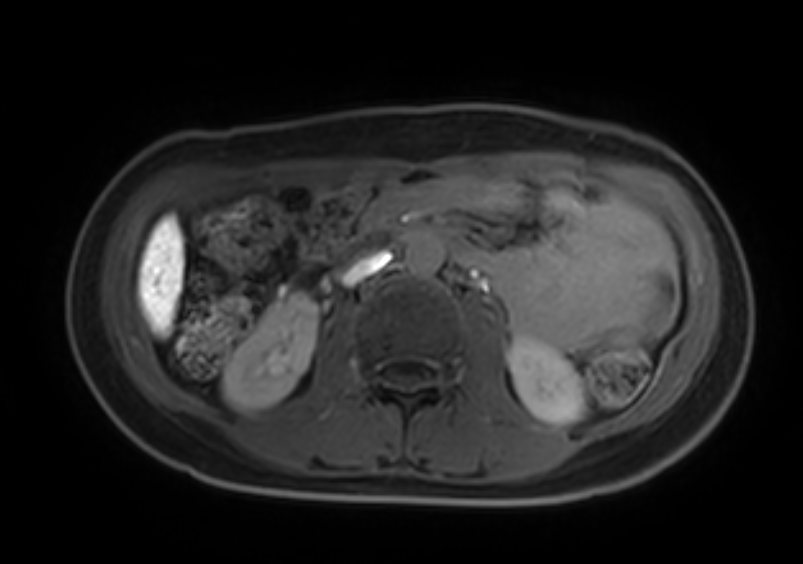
Gd-EOB-DTPA MRI, hepatobiliary phase, before liver resection, axial image.
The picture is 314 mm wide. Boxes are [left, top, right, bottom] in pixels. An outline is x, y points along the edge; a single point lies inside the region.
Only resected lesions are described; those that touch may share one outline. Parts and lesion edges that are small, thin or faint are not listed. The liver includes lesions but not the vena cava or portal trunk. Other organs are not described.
The liver is seen at outline 166,221 171,221 179,234 182,265 170,320 164,328 158,328 143,301 141,277 153,235. The right paraspinal muscle group (erector spinae) is seen at (358, 434). The left paraspinal muscle group (erector spinae) lies at outline 461,396 501,427 561,436 562,453 544,468 508,478 488,477 483,459 473,474 425,468 425,462 412,454 412,429 422,415 452,408.
This slice passes through no resected lesion.